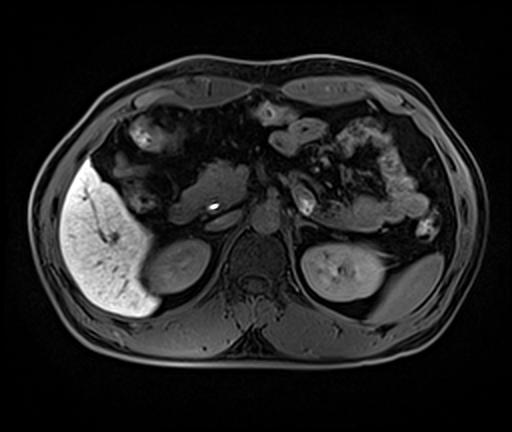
Hepatobiliary-phase MRI of the liver with Gd-EOB-DTPA, axial slice.
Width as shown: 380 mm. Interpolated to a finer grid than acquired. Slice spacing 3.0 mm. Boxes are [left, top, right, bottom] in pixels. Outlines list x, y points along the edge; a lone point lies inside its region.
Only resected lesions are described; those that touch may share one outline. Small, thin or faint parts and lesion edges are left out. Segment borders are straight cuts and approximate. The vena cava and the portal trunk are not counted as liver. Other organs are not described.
The liver lies at outline 84,162 89,162 97,177 113,188 125,211 147,234 147,249 137,270 137,281 141,289 157,302 147,315 122,315 92,303 84,295 66,265 60,245 60,216 66,194. The spleen is seen at outline 434,256 443,258 441,277 437,283 403,315 391,321 372,323 370,316 386,303 394,284 418,262. The right paraspinal muscle group is seen at outline 218,296 223,296 223,301 230,310 236,304 249,304 251,308 249,329 242,327 241,335 225,349 209,353 156,351 138,347 134,343 132,334 173,324 201,310 206,304 217,300. Left paraspinal muscle group: outline 262,302 273,304 278,312 285,312 290,304 297,304 335,326 336,338 342,330 353,330 377,336 377,345 357,353 282,351 266,335 266,328 260,325 258,308.
No resected lesion lies on this slice.